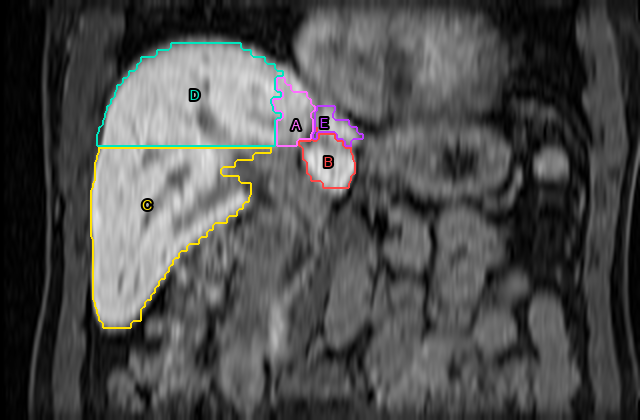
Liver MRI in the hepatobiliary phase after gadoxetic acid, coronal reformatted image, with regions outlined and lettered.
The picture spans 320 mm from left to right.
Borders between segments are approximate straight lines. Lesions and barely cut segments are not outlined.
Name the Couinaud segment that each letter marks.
A: segment IV
B: segment I
C: segment V
D: segment VIII
E: segment II